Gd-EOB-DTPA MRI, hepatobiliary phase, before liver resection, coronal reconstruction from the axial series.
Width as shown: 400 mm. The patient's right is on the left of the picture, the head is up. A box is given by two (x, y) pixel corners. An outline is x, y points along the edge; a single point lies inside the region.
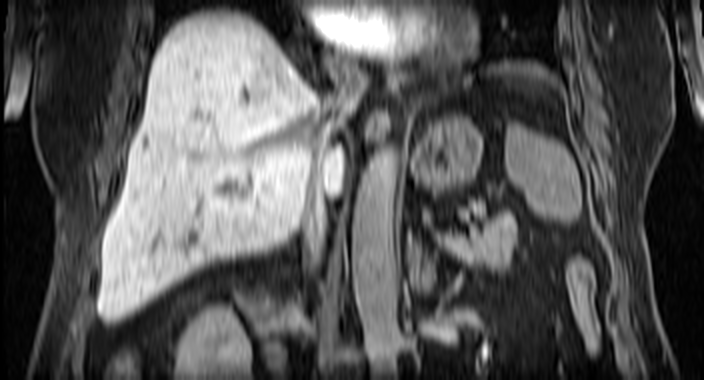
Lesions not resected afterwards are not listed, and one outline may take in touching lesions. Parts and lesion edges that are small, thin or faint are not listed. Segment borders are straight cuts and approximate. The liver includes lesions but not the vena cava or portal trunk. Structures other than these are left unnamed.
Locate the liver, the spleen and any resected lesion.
The liver lies at outline (217, 5) (252, 16) (279, 56) (315, 91) (315, 120) (325, 125) (313, 149) (301, 215) (291, 236) (262, 258) (234, 258) (201, 268) (163, 289) (120, 326) (103, 326) (96, 310) (102, 238) (140, 130) (148, 75) (162, 38) (187, 16) (214, 11) and outline (329, 153) (343, 154) (343, 172) (345, 178) (341, 186) (341, 193) (338, 200) (331, 200) (330, 196) (324, 193) (324, 175) (322, 172) (322, 164) (326, 162). The spleen lies at outline (511, 121) (527, 132) (538, 132) (541, 137) (546, 137) (569, 159) (573, 183) (577, 186) (577, 215) (570, 221) (555, 221) (552, 215) (538, 215) (524, 191) (508, 178) (506, 133).